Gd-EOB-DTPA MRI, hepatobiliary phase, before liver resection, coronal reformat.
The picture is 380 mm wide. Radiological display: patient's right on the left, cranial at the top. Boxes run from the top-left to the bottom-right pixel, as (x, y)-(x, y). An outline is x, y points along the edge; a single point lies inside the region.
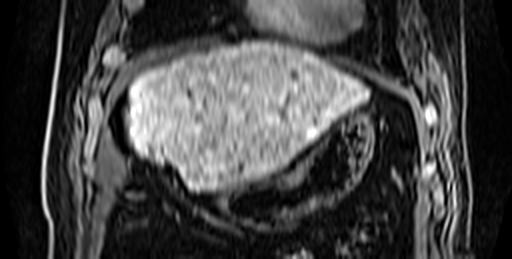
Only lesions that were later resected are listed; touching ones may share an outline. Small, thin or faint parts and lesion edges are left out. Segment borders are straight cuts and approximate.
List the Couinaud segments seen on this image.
Segments II, III and IV.
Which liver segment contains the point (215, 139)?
Segment III.
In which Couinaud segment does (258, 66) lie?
Segment II.
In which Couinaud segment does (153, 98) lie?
Segment IV.
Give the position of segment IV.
Outline (178, 57) (185, 57) (185, 67) (175, 94) (175, 108) (165, 134) (167, 140) (163, 142) (160, 157) (147, 157) (145, 153) (139, 153) (134, 142) (130, 140) (130, 90) (134, 82) (148, 69) (156, 69) (158, 65) (170, 65).